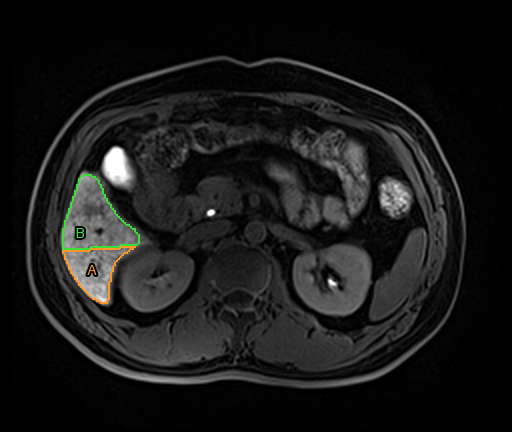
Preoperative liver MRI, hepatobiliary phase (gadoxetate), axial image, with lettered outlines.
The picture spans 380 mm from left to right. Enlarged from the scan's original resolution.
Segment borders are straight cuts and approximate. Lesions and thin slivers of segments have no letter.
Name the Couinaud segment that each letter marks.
A: Couinaud segment VI
B: Couinaud segment V